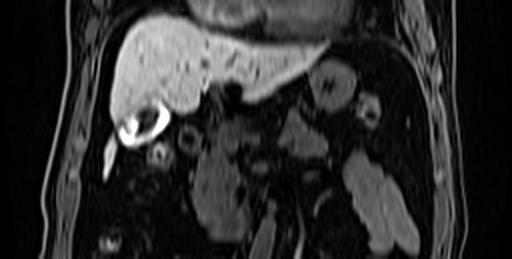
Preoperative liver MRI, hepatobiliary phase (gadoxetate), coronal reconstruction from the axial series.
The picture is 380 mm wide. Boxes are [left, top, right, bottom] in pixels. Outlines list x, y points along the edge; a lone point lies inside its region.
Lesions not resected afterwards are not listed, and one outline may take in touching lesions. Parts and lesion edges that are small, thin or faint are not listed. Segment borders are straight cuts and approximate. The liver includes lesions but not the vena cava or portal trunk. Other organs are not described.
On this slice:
- Liver: outline 110,138 119,138 119,140 115,142 115,156 111,159 113,164 105,177 104,167 106,163 104,160 104,154 106,152 106,142 108,142 and box [110, 12, 327, 116]
No lesion that was later resected is cut by this slice.